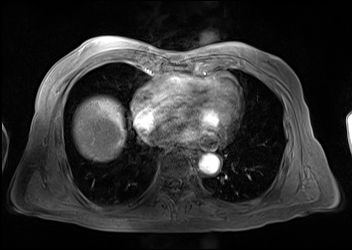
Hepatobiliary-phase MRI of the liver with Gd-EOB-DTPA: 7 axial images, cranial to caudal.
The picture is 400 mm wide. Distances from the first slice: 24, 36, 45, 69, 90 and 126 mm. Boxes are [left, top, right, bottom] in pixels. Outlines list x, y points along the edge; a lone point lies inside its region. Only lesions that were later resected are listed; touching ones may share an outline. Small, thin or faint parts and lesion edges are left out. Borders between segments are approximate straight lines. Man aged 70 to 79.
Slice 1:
Cuts segments 4, 7 and 8. Hepatic lesion at [74, 105, 120, 156], in segment 8, longest diameter 60 mm here.
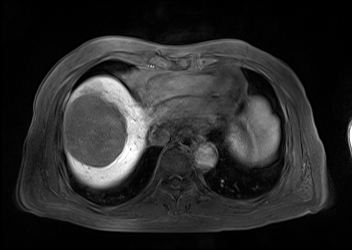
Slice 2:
Cuts segments 4, 7 and 8. Hepatic lesion at [64, 93, 127, 167], in segment 8 with extension into segment 7, longest diameter 89 mm here, darker than the surrounding parenchyma.
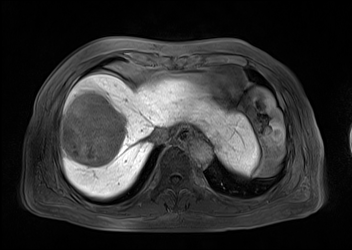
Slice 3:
Cuts segments 2, 4, 7 and 8. Hepatic lesion at [60, 91, 126, 166], lying in segment 8 with extension into segment 7, longest diameter 88 mm here, hypointense relative to the liver.
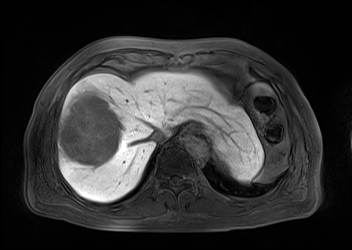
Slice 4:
Cuts segments 1, 2, 4, 7 and 8. Hepatic lesion at [59, 89, 125, 165], in segment 8, partly also segment 7, longest diameter 88 mm here, hypointense relative to the liver.
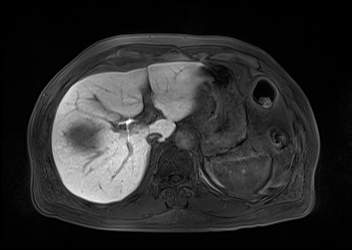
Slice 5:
Cuts segments 1, 3, 4, 5 and 6. Hepatic lesion at [64, 118, 102, 152], in segment 5, longest diameter 46 mm here, hypointense relative to the liver.
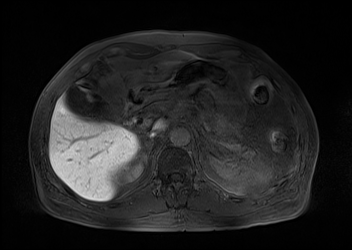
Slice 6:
Cuts segments 5 and 6.
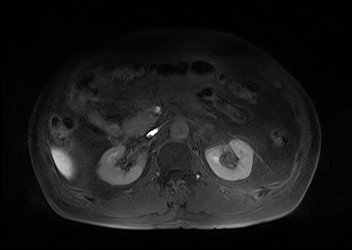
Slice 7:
Cuts the liver.
Impression: hepatic lesion in segment 8 with extension into segment 7, up to 90 mm across; later resected. Pathology after resection: hepatocellular carcinoma.